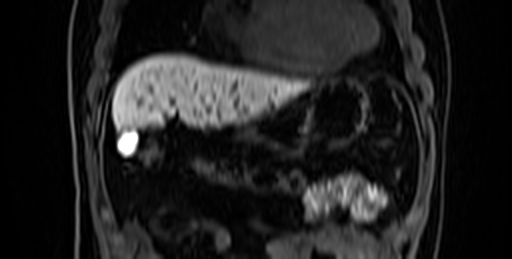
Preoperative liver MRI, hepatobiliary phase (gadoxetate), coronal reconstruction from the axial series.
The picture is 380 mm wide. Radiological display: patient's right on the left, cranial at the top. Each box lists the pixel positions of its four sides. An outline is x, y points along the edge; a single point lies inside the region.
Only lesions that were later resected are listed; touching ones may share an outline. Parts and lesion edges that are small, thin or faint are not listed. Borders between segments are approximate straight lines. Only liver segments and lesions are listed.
{"segment II (left lateral section, superior)": "left=184, top=57, right=309, bottom=96", "segment III (left lateral section, inferior)": "left=178, top=97, right=289, bottom=128", "segment IV (left medial section)": "left=112, top=53, right=189, bottom=128"}